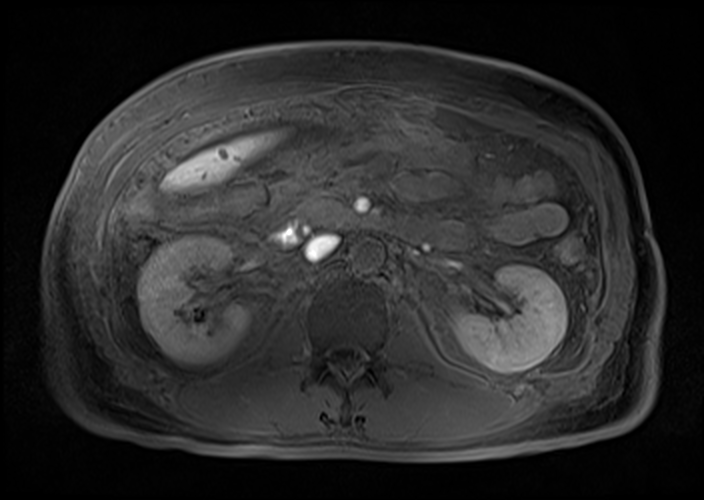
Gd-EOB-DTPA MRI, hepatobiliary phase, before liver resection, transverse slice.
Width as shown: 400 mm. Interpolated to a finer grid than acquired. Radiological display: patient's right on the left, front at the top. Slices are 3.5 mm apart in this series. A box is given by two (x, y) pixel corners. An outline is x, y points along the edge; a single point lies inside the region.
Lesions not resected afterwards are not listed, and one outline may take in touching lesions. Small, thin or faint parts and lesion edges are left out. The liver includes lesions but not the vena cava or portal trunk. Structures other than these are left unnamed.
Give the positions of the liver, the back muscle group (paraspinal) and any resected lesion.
The liver is seen at outline (274, 128) (283, 128) (289, 135) (275, 147) (246, 159) (237, 173) (213, 187) (203, 191) (160, 189) (162, 180) (170, 172) (202, 150) (236, 136). The right back muscle group (paraspinal) lies at (178, 374)-(341, 435). The left back muscle group (paraspinal) is seen at (354, 374)-(517, 443).